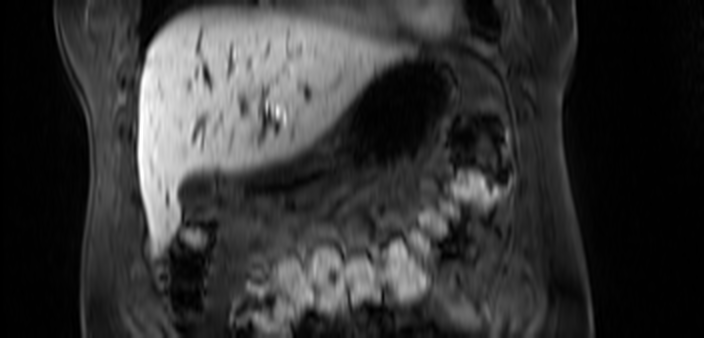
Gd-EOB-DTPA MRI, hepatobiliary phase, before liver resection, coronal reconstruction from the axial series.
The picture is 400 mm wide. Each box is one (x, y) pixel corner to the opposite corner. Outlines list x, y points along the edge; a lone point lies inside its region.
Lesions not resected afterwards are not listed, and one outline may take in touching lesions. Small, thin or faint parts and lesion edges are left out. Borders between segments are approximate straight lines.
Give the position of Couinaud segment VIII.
Outline 210,6 211,40 203,43 202,52 195,52 183,64 183,83 175,96 173,126 138,126 140,80 146,48 171,21 186,16 188,11 208,11.
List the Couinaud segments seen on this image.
Couinaud segments II, III, IV, V and VIII.
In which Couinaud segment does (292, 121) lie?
Couinaud segment III.